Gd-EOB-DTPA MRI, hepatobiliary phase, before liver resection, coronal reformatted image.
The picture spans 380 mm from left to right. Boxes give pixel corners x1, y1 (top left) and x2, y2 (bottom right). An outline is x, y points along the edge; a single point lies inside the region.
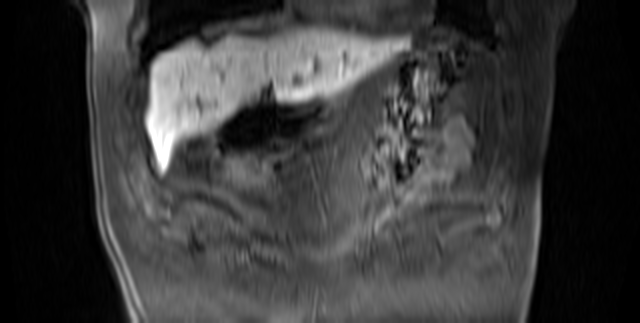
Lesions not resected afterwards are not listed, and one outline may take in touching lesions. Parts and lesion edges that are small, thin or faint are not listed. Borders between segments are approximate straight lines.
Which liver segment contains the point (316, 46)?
S2.
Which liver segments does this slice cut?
S2, S3 and S4.
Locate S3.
Outline 270,67 373,67 373,70 335,91 333,96 307,96 304,102 281,102 274,90 274,82 280,73 271,71.